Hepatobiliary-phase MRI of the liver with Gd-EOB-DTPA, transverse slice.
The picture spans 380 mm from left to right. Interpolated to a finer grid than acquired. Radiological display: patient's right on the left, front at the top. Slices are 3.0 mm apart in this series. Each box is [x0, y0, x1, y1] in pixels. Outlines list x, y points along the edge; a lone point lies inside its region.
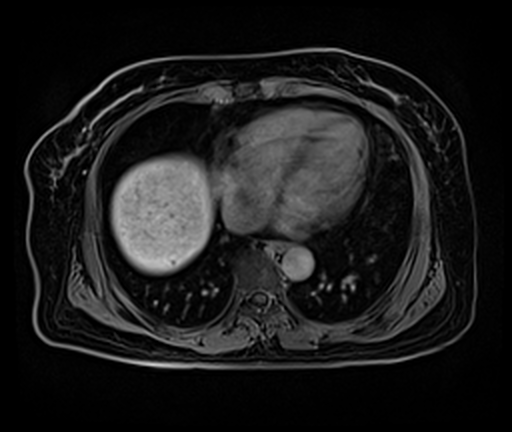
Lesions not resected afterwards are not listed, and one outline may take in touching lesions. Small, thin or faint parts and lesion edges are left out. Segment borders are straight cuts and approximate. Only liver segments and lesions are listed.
Anatomy and findings:
- Segment IV: (175, 181)
- Segment VII: (168, 262)
- Segment VIII: (145, 229)